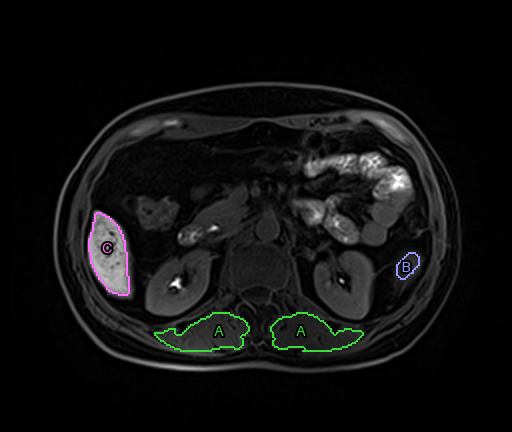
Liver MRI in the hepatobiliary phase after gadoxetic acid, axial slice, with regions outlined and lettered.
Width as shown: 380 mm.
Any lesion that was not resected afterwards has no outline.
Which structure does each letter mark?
A: back muscle group (paraspinal)
B: spleen
C: liver